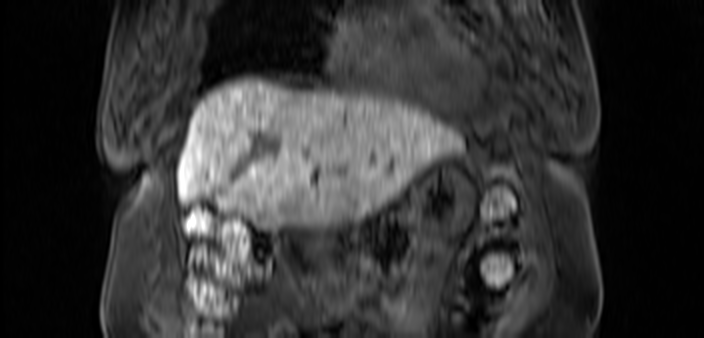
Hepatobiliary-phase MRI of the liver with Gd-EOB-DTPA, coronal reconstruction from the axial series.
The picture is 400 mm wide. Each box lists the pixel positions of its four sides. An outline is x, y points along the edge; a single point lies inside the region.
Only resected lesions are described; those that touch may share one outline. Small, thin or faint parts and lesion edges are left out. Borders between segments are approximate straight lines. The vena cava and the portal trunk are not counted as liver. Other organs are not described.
Anatomy and findings:
- Liver: left=176, top=69, right=463, bottom=226